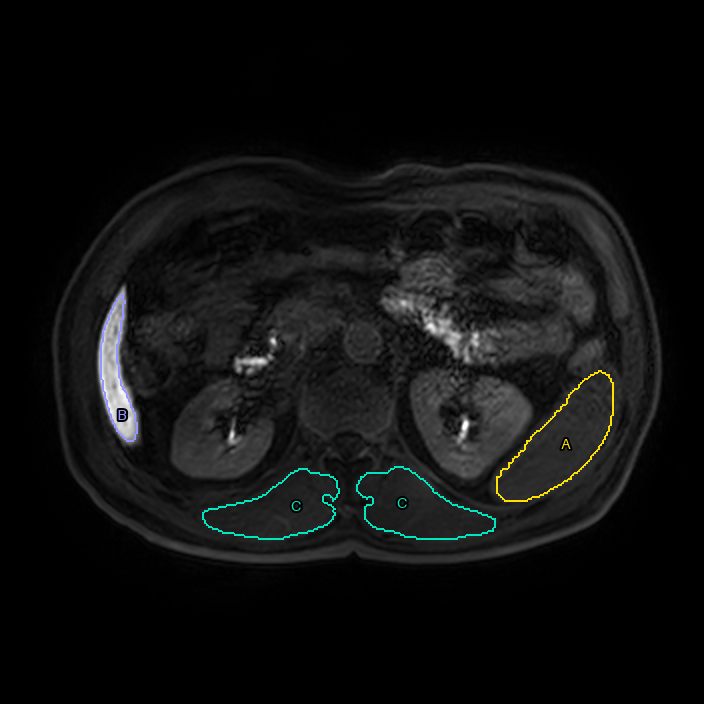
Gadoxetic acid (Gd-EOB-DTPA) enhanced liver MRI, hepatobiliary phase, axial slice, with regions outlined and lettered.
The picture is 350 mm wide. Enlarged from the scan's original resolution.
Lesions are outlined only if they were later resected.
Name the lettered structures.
A: spleen
B: liver
C: paraspinal muscle group (erector spinae)